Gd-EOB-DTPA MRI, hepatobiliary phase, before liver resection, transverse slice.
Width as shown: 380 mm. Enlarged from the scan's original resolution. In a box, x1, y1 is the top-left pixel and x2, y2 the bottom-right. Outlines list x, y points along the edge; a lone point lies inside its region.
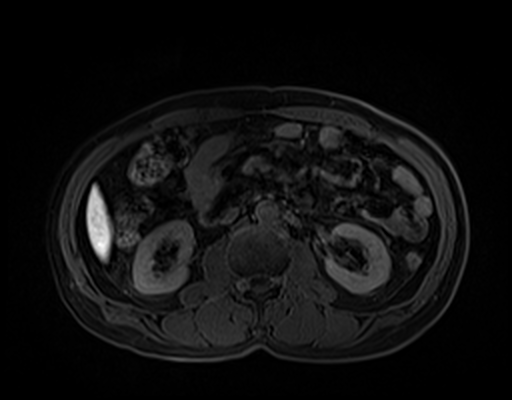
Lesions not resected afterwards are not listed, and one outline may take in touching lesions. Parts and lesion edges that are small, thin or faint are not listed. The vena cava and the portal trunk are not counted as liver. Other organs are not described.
Anatomy and findings:
- Liver: x1=88 y1=192 x2=107 y2=255
- Right paraspinal muscle group: x1=160 y1=296 x2=249 y2=345
- Left paraspinal muscle group: x1=264 y1=298 x2=357 y2=347
No lesion that was later resected is cut by this slice.